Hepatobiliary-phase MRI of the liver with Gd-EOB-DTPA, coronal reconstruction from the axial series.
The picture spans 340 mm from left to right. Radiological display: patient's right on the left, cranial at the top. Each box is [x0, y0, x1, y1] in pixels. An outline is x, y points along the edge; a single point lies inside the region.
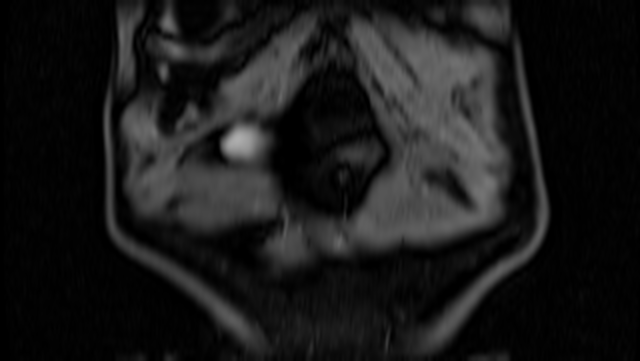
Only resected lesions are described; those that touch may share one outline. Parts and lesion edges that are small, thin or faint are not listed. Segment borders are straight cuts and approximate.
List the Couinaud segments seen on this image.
Couinaud segment III.